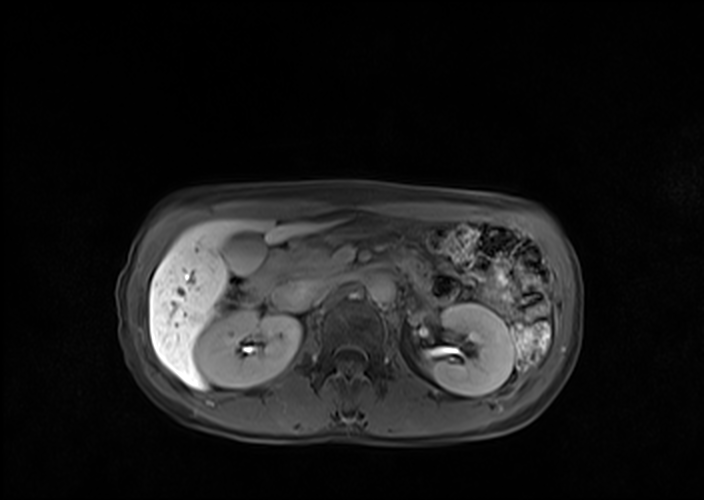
Liver MRI in the hepatobiliary phase after gadoxetic acid, axial image.
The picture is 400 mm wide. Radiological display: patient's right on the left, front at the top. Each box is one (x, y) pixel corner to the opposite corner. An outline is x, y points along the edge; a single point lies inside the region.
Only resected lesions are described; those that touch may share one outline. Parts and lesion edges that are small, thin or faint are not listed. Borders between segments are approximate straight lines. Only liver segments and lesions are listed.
Located structures:
- Segment III: outline 328,222 333,222 333,225 323,229 316,229 305,235 292,235 281,243 266,243 266,234 273,232 282,224 327,224
- Segment IV: outline 222,220 261,220 275,222 275,227 269,233 259,229 238,229 235,233 226,235 222,229
- Segment V: outline 206,220 221,220 225,234 221,253 229,279 223,293 215,298 209,321 195,338 191,359 168,367 158,357 152,343 150,282 168,248 188,228
- Segment VI: outline 188,360 191,360 193,365 203,374 207,382 207,391 200,391 184,383 170,369 172,366 177,366
No lesion that was later resected is cut by this slice.